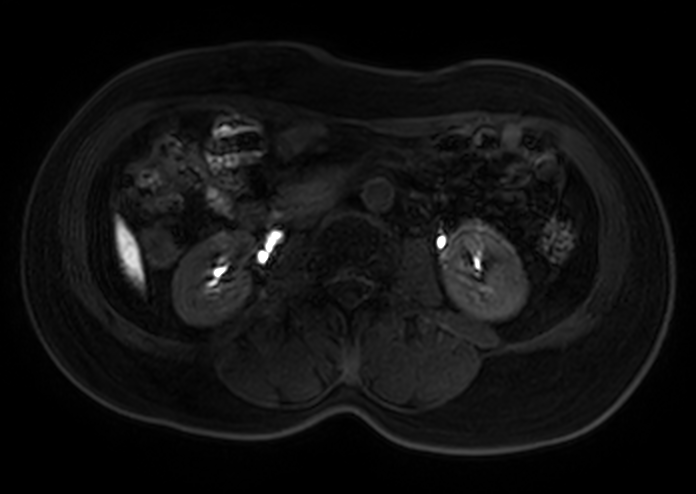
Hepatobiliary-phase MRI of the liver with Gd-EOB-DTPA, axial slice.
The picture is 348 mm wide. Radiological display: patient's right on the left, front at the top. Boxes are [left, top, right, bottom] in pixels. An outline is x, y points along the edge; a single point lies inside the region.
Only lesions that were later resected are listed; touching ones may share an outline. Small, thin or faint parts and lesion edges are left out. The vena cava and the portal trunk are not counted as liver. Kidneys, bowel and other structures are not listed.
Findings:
- Liver: outline 116,216 128,230 131,230 135,234 137,249 139,250 139,257 143,264 147,285 145,283 138,283 135,279 132,279 122,267 122,260 120,259 120,252 118,251 118,242 116,241 116,234 114,233
- Right paraspinal muscle group (erector spinae): [216, 304, 335, 409]
- Left paraspinal muscle group (erector spinae): [362, 312, 475, 405]
No resected lesion lies on this slice.